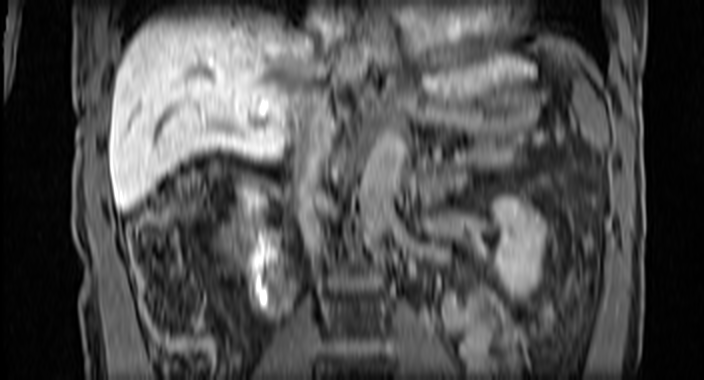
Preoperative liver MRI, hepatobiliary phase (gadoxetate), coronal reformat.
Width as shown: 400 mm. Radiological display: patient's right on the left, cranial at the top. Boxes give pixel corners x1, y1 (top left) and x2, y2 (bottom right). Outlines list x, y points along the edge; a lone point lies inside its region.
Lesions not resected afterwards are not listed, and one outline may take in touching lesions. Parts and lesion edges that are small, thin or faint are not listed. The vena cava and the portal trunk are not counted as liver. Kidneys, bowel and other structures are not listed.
The liver is seen at outline 171,5 274,5 275,19 289,32 313,38 325,67 330,73 333,69 335,83 320,79 313,85 312,105 291,106 291,130 285,133 282,152 235,152 232,147 193,152 177,164 174,173 157,178 136,205 117,210 108,162 116,69 126,43 142,22 158,11 168,11 and outline 495,58 522,58 525,63 534,63 537,77 503,83 496,94 473,94 472,105 453,105 450,99 437,99 422,88 423,74 456,74 458,69 480,69 483,63 492,63. The spleen is seen at outline 579,79 585,80 601,106 603,125 607,128 603,141 592,141 590,136 585,136 584,128 578,120 574,91 580,88.
No resected lesion lies on this slice.